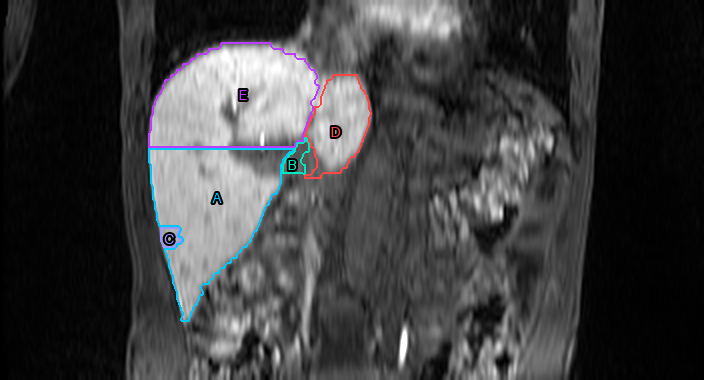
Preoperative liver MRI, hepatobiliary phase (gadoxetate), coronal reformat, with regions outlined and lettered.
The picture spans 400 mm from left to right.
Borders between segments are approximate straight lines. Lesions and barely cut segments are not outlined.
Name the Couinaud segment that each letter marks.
A: Couinaud segment V
B: Couinaud segment IV
C: Couinaud segment VI
D: Couinaud segment I
E: Couinaud segment VIII